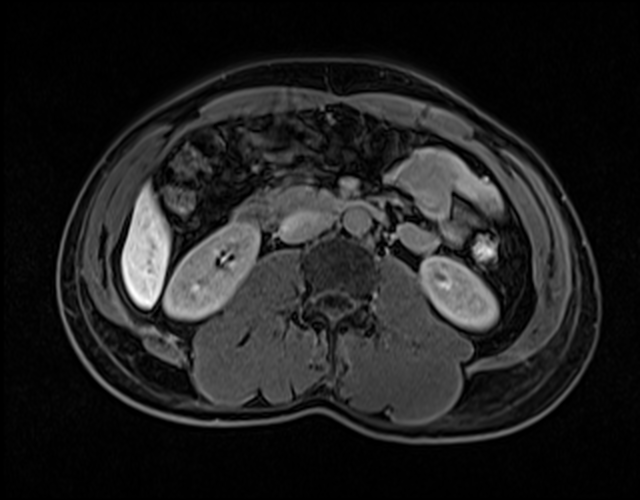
Gd-EOB-DTPA MRI, hepatobiliary phase, before liver resection, axial slice.
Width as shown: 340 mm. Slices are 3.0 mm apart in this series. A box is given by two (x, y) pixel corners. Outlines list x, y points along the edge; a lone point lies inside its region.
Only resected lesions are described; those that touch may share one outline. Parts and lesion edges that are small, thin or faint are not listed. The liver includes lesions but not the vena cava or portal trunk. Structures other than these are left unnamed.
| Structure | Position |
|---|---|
| liver | (122, 190)-(167, 305) |
| right paraspinal musculature | (192, 330)-(323, 403) |
| left paraspinal musculature | (340, 332)-(461, 423) |
No lesion that was later resected is cut by this slice.